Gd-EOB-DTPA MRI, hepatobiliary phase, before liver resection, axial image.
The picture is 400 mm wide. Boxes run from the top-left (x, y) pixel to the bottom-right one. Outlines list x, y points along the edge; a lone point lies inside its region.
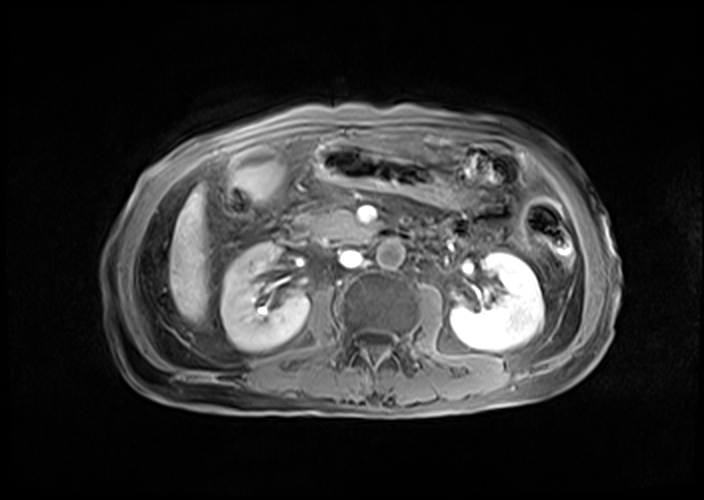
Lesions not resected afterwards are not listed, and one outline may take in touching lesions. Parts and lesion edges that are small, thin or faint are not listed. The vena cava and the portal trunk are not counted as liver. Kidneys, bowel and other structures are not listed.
The liver is seen at outline 200,184 207,186 203,212 207,319 205,323 194,323 178,309 172,293 170,244 184,202. The right back muscle group (paraspinal) occupies outline 310,360 338,372 351,366 369,376 369,389 356,401 334,399 305,391 264,391 250,385 248,376 252,372 264,368 279,368 291,372. The left back muscle group (paraspinal) is seen at (423, 385).